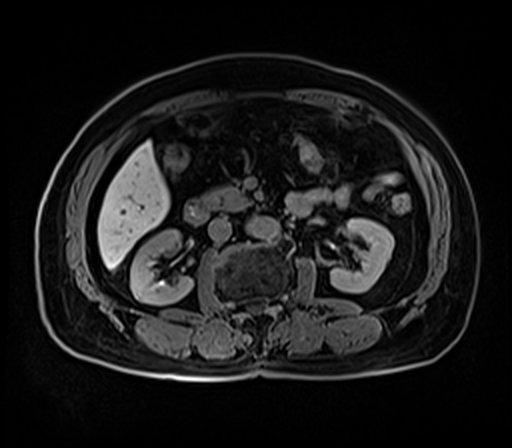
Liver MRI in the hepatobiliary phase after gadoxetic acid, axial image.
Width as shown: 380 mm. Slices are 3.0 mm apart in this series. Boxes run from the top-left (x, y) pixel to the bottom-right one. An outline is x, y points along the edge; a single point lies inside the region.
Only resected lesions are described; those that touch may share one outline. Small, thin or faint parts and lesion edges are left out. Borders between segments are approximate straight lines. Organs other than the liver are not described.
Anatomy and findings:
- Segment 5: outline 146,142 151,142 153,159 167,190 167,197 169,198 167,209 165,211 102,211 106,192 114,176 120,171 126,160
- Segment 6: outline 100,212 165,212 165,215 157,225 135,240 117,265 108,267 104,263 98,243